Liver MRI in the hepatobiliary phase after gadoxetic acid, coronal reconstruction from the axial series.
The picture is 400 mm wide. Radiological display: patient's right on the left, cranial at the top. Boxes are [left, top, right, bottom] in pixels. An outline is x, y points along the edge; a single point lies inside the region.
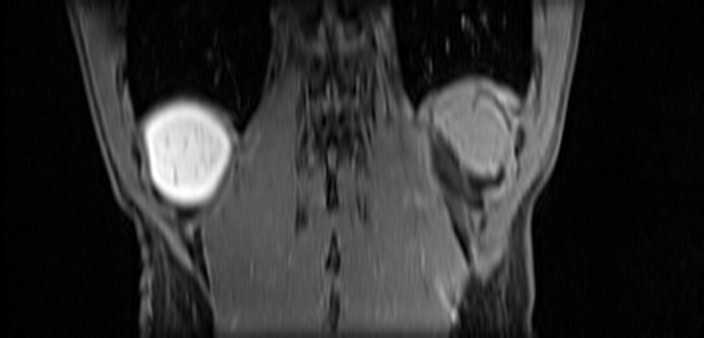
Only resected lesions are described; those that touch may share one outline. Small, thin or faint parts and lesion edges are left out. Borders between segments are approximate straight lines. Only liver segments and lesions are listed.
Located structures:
- Segment VI: [146, 121, 229, 200]
- Segment VII: [152, 100, 213, 120]
This slice passes through no resected lesion.